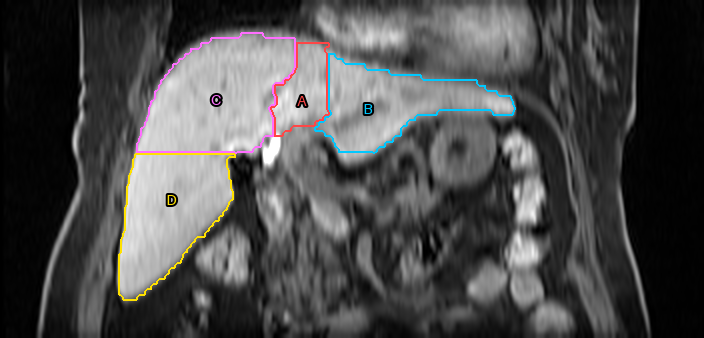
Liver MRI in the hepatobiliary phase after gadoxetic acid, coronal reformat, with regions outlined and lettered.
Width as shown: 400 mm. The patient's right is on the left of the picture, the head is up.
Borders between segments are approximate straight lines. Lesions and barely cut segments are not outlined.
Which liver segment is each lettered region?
A: segment 4
B: segment 2
C: segment 8
D: segment 5